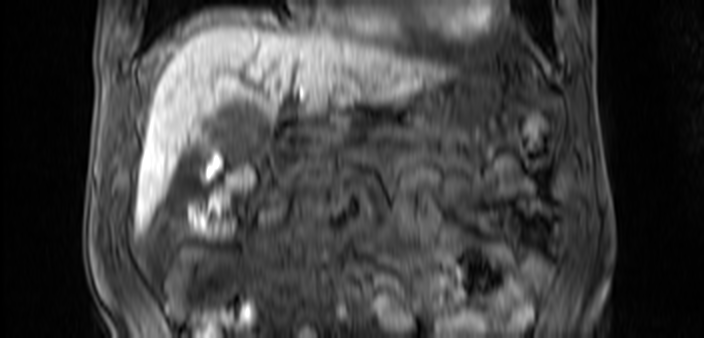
Liver MRI in the hepatobiliary phase after gadoxetic acid, coronal reconstruction from the axial series.
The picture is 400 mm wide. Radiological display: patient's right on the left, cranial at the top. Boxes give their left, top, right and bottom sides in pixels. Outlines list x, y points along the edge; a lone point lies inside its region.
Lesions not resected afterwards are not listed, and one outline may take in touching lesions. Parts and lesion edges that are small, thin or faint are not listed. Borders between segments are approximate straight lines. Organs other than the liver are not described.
Segment II (left lateral section, superior) lies at outline (318, 37) (374, 42) (377, 48) (393, 48) (395, 53) (406, 53) (409, 58) (444, 63) (451, 72) (441, 83) (427, 83) (424, 89) (413, 89) (402, 99) (301, 100) (300, 95) (306, 93) (312, 72). Segment III (left lateral section, inferior) lies at outline (303, 100) (352, 100) (353, 104) (352, 105) (327, 105) (324, 110) (317, 110) (314, 115) (301, 115) (300, 114) (300, 107). Segment IV (left medial section) occupies outline (227, 21) (244, 21) (259, 32) (317, 37) (305, 93) (285, 94) (279, 101) (273, 112) (275, 135) (262, 152) (219, 152) (203, 147) (196, 137) (181, 149) (176, 163) (172, 107) (182, 67) (178, 53) (191, 37). Segment V (right anterior section, inferior): outline (149, 121) (173, 121) (175, 167) (149, 220) (139, 226) (136, 220) (138, 180). Segment VIII (right anterior section, superior) is seen at outline (177, 53) (181, 67) (179, 77) (175, 80) (175, 98) (171, 107) (173, 120) (150, 120) (154, 96) (162, 75). The focal liver lesion lies at outline (225, 100) (254, 100) (261, 111) (273, 112) (271, 130) (275, 135) (270, 147) (265, 147) (262, 152) (221, 152) (218, 147) (206, 146) (202, 122) (208, 120) (211, 111) (218, 111), in segment IV, longest diameter 43 mm here, hypointense to the surrounding liver.